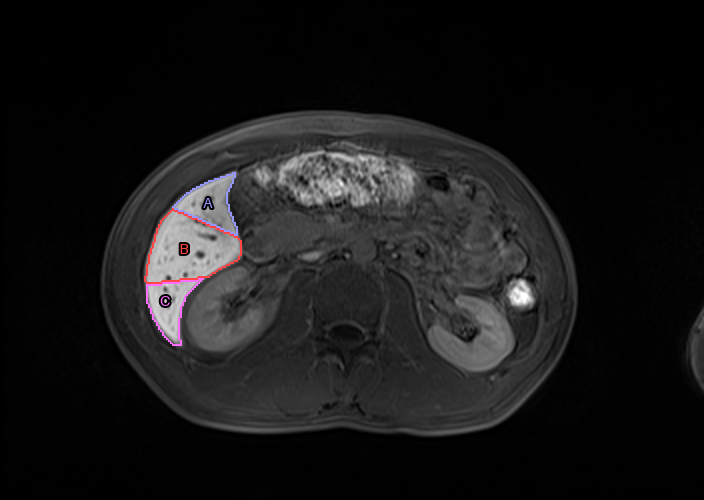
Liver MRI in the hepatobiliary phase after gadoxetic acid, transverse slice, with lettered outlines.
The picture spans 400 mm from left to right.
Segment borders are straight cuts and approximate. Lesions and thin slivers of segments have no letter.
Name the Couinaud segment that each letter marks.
A: Couinaud segment IV
B: Couinaud segment V
C: Couinaud segment VI